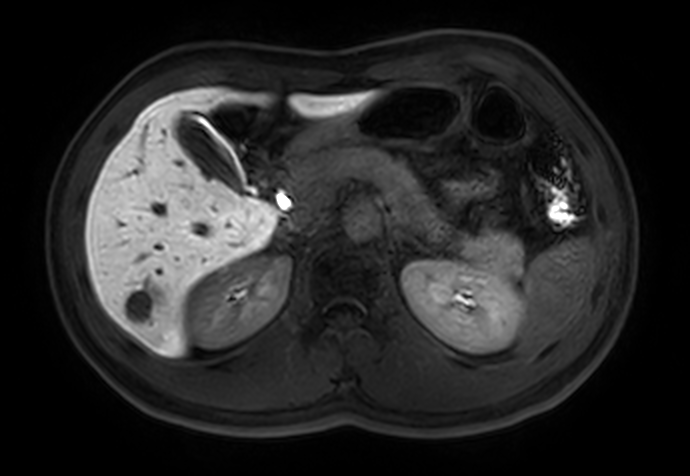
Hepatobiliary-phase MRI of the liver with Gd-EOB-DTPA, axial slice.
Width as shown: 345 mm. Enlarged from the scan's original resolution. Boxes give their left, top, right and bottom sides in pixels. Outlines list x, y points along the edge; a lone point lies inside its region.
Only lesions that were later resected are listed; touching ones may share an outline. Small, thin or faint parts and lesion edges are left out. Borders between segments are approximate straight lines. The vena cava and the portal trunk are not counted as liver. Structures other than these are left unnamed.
The liver occupies outline (200, 88) (221, 88) (245, 97) (220, 101) (205, 109) (180, 109) (173, 120) (175, 141) (204, 178) (217, 180) (238, 196) (265, 204) (275, 221) (259, 247) (206, 271) (187, 288) (181, 304) (183, 351) (179, 355) (164, 355) (120, 325) (102, 305) (88, 267) (86, 216) (92, 190) (108, 156) (132, 129) (136, 118) (162, 98) and outline (362, 92) (367, 92) (371, 95) (361, 105) (353, 109) (348, 109) (347, 111) (334, 113) (333, 115) (304, 115) (290, 103) (290, 98) (296, 94) (339, 96) (340, 94) (361, 94). Spleen: outline (578, 234) (589, 240) (591, 248) (591, 277) (581, 292) (579, 307) (533, 349) (520, 351) (516, 342) (528, 323) (530, 268) (558, 244) (573, 242). The right paraspinal musculature occupies outline (290, 344) (302, 358) (333, 350) (339, 362) (335, 377) (329, 378) (329, 391) (305, 405) (228, 407) (188, 395) (172, 379) (243, 372) (264, 360) (277, 358). The left paraspinal musculature occupies outline (354, 342) (365, 342) (368, 350) (375, 350) (380, 356) (390, 342) (407, 342) (458, 372) (503, 374) (503, 383) (485, 399) (465, 407) (412, 409) (386, 405) (362, 387) (362, 376) (350, 363). The liver lesion is seen at outline (138, 288) (145, 288) (151, 292) (153, 313) (149, 319) (141, 323) (132, 323) (128, 321) (124, 313) (124, 300) (130, 292), lying in segment 6, measuring 19 mm on this slice, darker than the surrounding parenchyma.